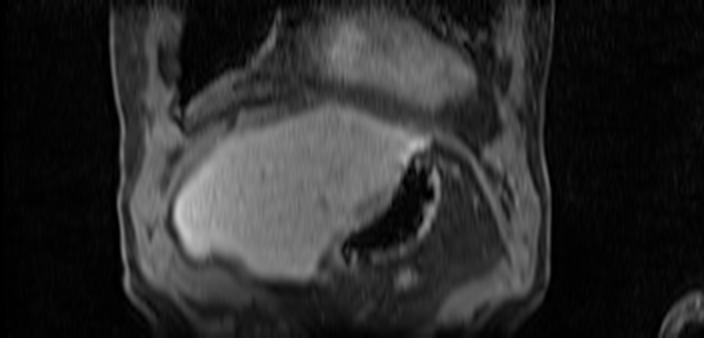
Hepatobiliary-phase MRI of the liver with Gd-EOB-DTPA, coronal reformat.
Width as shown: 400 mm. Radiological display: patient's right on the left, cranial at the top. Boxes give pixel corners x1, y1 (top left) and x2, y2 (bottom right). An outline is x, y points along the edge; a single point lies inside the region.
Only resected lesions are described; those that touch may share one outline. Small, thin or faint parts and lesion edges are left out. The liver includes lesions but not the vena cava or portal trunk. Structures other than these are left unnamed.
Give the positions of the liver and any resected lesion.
The liver is seen at outline 339,106 397,127 428,127 431,135 394,184 341,223 319,254 316,274 251,279 229,253 206,247 205,257 195,258 188,252 174,207 211,137 264,127 267,116.
No lesion that was later resected is cut by this slice.